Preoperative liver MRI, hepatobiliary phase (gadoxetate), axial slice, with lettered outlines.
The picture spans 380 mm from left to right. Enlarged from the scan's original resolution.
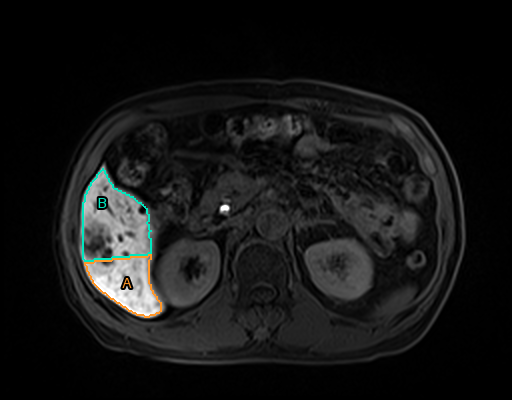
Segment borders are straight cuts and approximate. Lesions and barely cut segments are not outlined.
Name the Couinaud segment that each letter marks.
A: segment VI
B: segment V